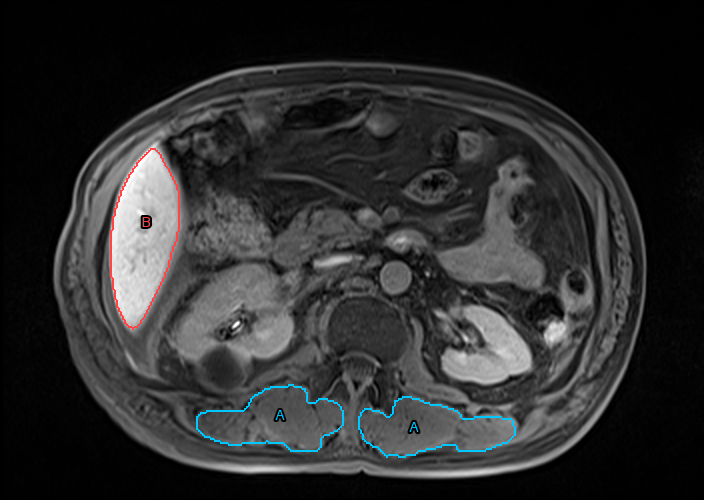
Hepatobiliary-phase MRI of the liver with Gd-EOB-DTPA, axial slice, with lettered outlines.
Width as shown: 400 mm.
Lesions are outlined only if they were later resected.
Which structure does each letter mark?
A: back muscle group (paraspinal)
B: liver